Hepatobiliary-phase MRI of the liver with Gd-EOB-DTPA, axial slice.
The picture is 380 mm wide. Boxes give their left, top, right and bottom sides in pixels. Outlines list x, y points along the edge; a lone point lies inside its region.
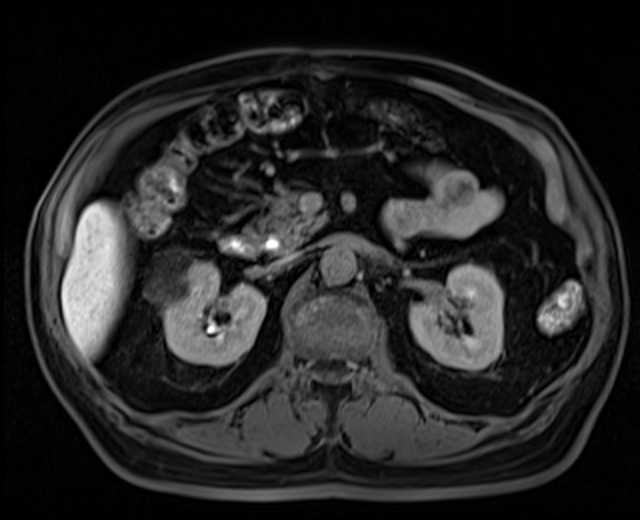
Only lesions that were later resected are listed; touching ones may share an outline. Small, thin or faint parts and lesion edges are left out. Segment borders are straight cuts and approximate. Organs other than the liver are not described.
Segment V: left=60, top=200, right=129, bottom=307. Segment VI: left=62, top=304, right=121, bottom=355.